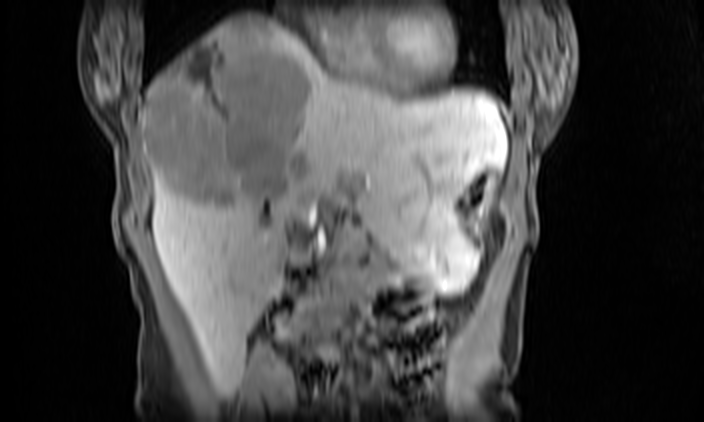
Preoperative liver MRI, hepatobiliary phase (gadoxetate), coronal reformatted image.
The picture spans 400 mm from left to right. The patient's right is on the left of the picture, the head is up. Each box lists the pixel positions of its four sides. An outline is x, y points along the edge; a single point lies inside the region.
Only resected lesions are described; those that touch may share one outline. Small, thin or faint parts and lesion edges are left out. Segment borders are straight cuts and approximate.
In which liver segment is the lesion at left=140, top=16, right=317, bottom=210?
S8.
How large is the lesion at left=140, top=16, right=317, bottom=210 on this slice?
About 120 mm.
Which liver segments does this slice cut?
S1, S2, S3, S4, S5 and S8.
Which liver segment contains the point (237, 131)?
S8.